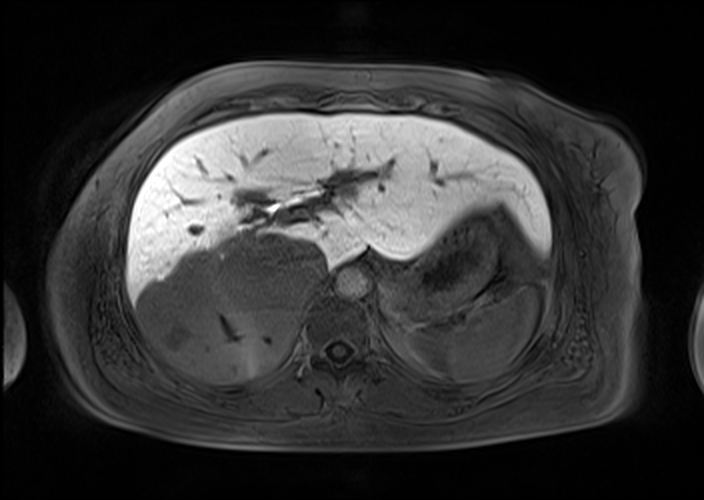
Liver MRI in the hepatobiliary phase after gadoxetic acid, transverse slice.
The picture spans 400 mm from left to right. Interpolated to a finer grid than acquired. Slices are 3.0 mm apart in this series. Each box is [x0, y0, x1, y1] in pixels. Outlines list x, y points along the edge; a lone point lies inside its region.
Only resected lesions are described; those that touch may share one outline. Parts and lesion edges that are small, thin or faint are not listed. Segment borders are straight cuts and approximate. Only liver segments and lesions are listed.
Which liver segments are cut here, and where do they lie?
Segment I (caudate lobe) occupies outline 324,212 341,214 365,244 365,249 355,257 329,269 326,254 313,241 290,235 294,224 313,222. Segment III (left lateral section, inferior) lies at outline 344,114 431,116 519,156 535,174 545,198 551,249 540,251 518,216 498,201 480,203 462,213 411,259 382,255 340,213 344,200 368,175 367,169 346,165 346,136 340,117. Segment IV (left medial section) is seen at outline 274,112 339,116 345,136 345,165 327,177 318,177 313,189 307,193 274,197 261,189 254,191 192,135 196,130 224,120. Segment V (right anterior section, inferior) lies at outline 188,134 242,182 251,186 249,211 270,226 283,228 285,239 291,243 128,219 134,196 154,162 164,150. Segment VI (right posterior section, inferior): outline 128,220 293,244 309,274 309,293 297,324 297,343 287,359 259,377 243,381 200,381 178,371 156,353 136,321 134,306 126,291 124,244. The lesion is seen at outline 260,232 289,240 309,274 309,293 287,355 271,371 243,381 204,381 178,371 146,341 134,311 136,298 146,284 163,278 180,256 211,248 234,234, located in segment VI, measuring 99 mm on this slice, hypointense relative to the liver.